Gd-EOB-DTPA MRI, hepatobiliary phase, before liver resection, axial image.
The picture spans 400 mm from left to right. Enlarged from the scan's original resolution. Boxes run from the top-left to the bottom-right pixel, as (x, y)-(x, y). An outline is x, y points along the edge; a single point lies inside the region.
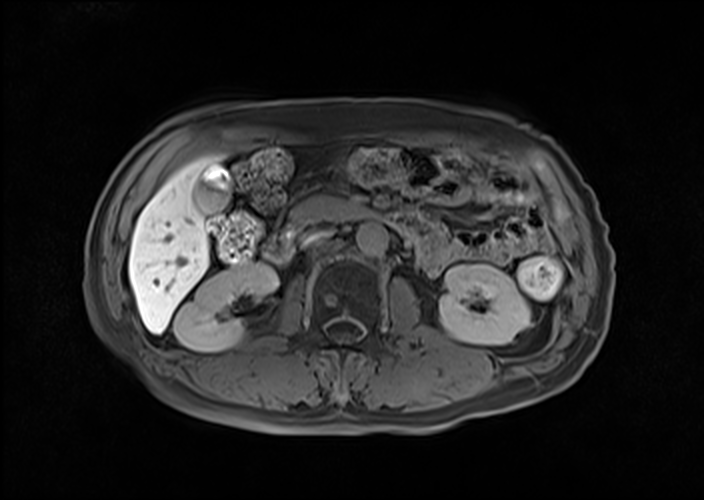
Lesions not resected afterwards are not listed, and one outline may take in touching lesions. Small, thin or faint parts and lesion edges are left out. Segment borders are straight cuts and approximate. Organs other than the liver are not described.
On this slice:
- Couinaud segment IV: outline (210, 152) (231, 152) (231, 153) (229, 155) (224, 155) (223, 157) (220, 157) (219, 159) (216, 159) (215, 161) (212, 161) (211, 163) (208, 163) (198, 173) (190, 164) (196, 159) (196, 156) (201, 156) (202, 154) (209, 154)
- Couinaud segment V: outline (186, 164) (199, 174) (191, 188) (191, 199) (209, 240) (209, 265) (134, 287) (128, 279) (128, 260) (138, 218) (160, 188)
- Couinaud segment VI: outline (200, 268) (207, 269) (173, 308) (165, 329) (161, 333) (152, 333) (142, 319) (134, 288)